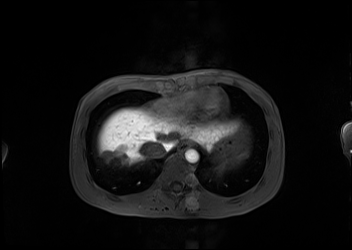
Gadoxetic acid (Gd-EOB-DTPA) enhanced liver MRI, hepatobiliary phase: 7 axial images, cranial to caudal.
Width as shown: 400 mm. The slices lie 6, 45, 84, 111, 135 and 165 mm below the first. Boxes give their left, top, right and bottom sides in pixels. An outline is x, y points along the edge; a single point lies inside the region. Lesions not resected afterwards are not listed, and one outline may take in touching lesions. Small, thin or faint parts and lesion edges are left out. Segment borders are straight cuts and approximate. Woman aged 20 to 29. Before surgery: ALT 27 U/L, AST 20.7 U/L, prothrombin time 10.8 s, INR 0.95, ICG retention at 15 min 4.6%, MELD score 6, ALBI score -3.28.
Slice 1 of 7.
Seen here: segments 1, 2, 4, 7 and 8. Liver lesion at left=99, top=143, right=128, bottom=168, in segment 7, longest diameter 36 mm here, hypointense to the surrounding liver.
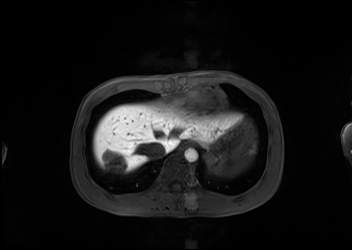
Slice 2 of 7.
Seen here: segments 1, 2, 4, 7 and 8. Liver lesion at left=101, top=148, right=127, bottom=174, lying in segment 7, longest diameter 35 mm here, darker than the surrounding parenchyma.
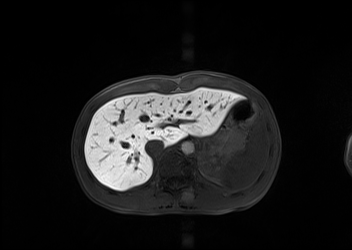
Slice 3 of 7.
Seen here: segments 1, 2, 4, 7 and 8.
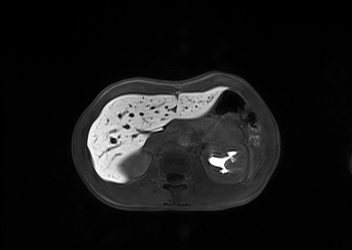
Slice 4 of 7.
Seen here: segments 3, 4, 5 and 6.
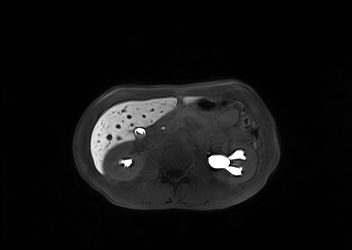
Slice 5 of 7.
Seen here: segments 3, 4, 5 and 6.
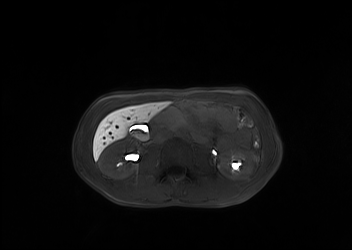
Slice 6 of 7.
Seen here: the liver.
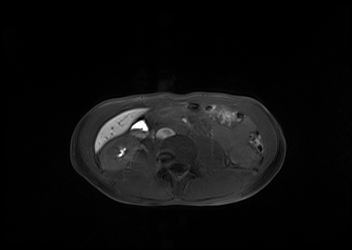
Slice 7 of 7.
Seen here: the liver.
Summary: liver lesion in segment 7, up to 36 mm across; later resected. Histology of the resected specimen: teratoma.
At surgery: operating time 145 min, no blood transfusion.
No post-hepatectomy liver failure of grade B or C was recorded.